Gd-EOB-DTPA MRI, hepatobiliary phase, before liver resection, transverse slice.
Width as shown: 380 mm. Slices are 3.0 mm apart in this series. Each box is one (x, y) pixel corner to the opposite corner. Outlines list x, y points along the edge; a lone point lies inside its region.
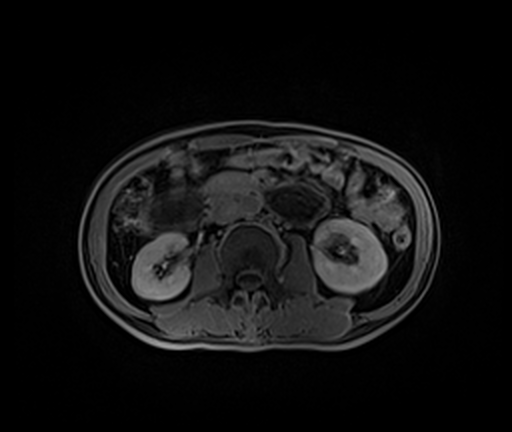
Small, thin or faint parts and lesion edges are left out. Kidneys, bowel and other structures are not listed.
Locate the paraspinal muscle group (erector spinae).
The right paraspinal muscle group (erector spinae) is seen at outline 206,296 213,296 215,303 224,310 229,310 236,304 243,306 241,331 237,333 164,333 156,325 158,314 165,314 178,306 201,300. The left paraspinal muscle group (erector spinae) lies at outline 294,294 313,302 320,308 337,308 340,312 347,312 349,314 347,331 337,337 268,337 262,335 258,329 258,310 262,306 269,306 270,310 275,310 276,304 280,300.